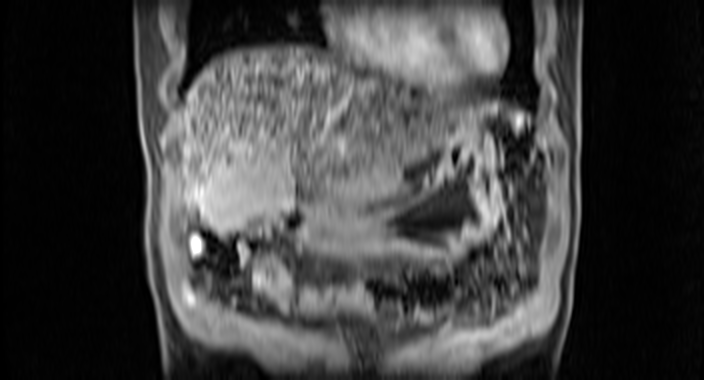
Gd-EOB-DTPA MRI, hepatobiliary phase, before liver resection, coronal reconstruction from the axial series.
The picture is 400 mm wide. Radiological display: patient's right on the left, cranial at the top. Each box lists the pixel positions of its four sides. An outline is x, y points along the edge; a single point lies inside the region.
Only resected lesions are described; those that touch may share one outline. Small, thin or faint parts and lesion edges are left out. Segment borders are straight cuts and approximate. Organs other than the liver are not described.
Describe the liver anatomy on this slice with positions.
S2 occupies outline (339, 63) (349, 64) (351, 79) (384, 79) (387, 90) (432, 90) (435, 95) (468, 95) (479, 106) (485, 106) (487, 114) (451, 115) (448, 126) (311, 126) (311, 116) (324, 116) (326, 106) (340, 104) (344, 80) (338, 77). S3 lies at left=296, top=126, right=445, bottom=189. S4 occupies outline (237, 53) (318, 53) (321, 63) (337, 64) (343, 88) (338, 105) (326, 105) (324, 115) (311, 115) (309, 125) (299, 128) (291, 215) (283, 215) (280, 226) (209, 231) (182, 188) (184, 112) (188, 91) (210, 64). The focal liver lesion is seen at left=198, top=153, right=293, bottom=231, located in S4, 61 mm across on this slice.